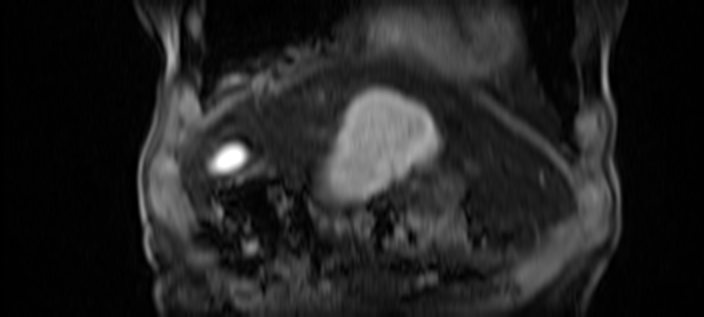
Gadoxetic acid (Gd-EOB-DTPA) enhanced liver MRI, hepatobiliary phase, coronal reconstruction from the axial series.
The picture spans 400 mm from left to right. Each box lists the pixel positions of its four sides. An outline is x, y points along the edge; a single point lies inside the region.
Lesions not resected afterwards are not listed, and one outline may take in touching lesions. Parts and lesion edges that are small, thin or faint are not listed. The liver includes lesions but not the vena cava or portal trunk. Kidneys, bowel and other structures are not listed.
{"liver": "left=326, top=85, right=435, bottom=205"}